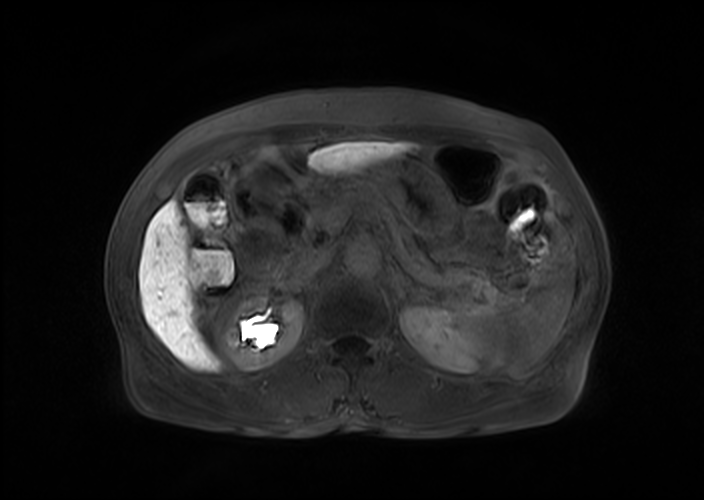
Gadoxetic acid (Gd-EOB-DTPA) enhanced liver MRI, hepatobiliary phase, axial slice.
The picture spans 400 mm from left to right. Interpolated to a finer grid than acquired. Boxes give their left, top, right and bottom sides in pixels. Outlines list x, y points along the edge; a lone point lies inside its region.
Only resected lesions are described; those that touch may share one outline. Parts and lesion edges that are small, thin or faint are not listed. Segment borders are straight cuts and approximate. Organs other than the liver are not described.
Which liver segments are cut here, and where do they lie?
S3 is seen at outline (338, 142) (349, 142) (350, 144) (361, 144) (362, 142) (411, 144) (411, 149) (404, 149) (335, 173) (324, 173) (308, 163) (308, 154) (323, 150). S5 occupies outline (168, 204) (173, 206) (175, 227) (183, 248) (183, 271) (144, 271) (140, 264) (148, 228) (156, 214). S6 lies at outline (140, 270) (185, 274) (189, 315) (199, 341) (217, 362) (215, 369) (200, 371) (182, 363) (156, 337) (144, 313).